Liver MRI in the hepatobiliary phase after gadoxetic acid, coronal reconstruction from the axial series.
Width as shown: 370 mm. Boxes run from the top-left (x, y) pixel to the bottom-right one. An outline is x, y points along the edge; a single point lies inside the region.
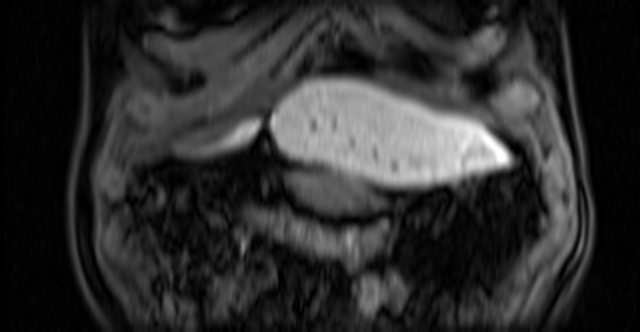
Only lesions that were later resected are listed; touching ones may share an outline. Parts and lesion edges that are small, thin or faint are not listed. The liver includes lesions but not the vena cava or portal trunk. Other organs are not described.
The liver lies at (224, 119) to (257, 144) and (272, 78) to (505, 186).
No resected lesion lies on this slice.